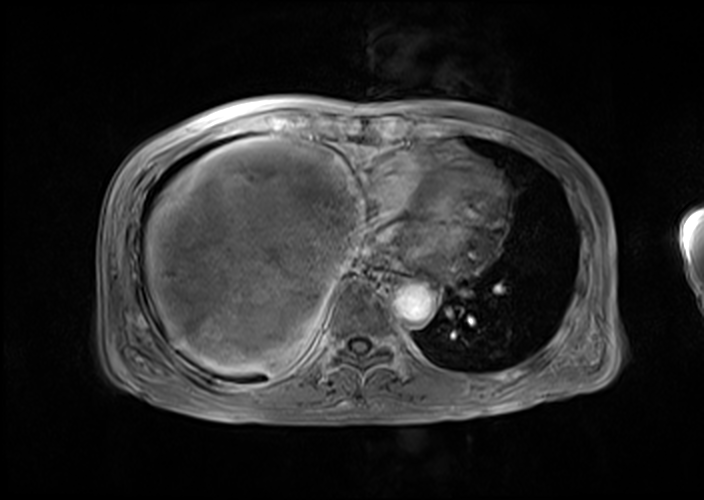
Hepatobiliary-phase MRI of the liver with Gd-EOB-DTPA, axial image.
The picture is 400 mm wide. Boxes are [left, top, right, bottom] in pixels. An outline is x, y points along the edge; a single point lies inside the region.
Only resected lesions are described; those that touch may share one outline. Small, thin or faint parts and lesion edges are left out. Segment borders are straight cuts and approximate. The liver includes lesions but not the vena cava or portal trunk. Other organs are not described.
Findings:
- Liver: [146, 136, 361, 375]
- Hepatic lesion: [154, 138, 357, 363]; lying in S8 with extension into S7; longest diameter 134 mm here; darker than the surrounding parenchyma